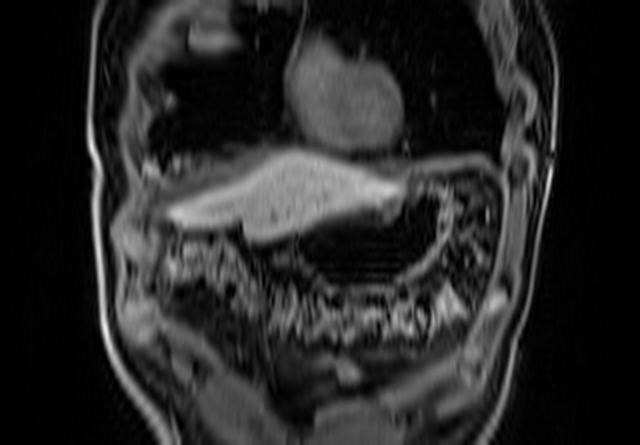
Gd-EOB-DTPA MRI, hepatobiliary phase, before liver resection, coronal reformatted image.
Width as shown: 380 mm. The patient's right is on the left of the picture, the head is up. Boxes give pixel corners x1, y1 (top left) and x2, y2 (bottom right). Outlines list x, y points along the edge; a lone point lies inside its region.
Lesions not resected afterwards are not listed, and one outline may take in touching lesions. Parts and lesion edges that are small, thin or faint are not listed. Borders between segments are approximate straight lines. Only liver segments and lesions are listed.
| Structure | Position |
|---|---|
| segment 2 | outline 286,152 318,152 321,157 332,157 335,162 348,162 351,167 362,167 373,177 390,182 391,190 268,191 270,183 280,170 |
| segment 3 | outline 263,192 387,195 380,201 353,206 351,211 321,216 298,232 282,232 280,237 257,242 246,236 242,218 |
| segment 4 | outline 275,152 285,152 279,170 267,191 261,193 239,221 231,221 228,227 187,227 184,221 180,221 178,208 185,202 192,202 213,187 224,187 237,177 246,177 |
This slice passes through no resected lesion.